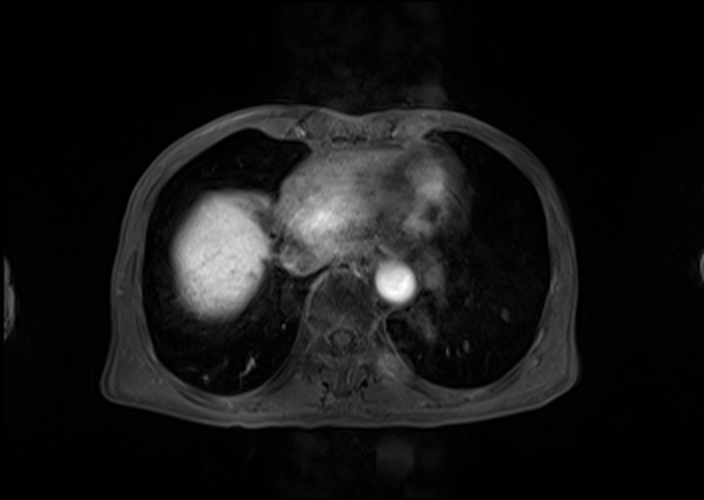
Gadoxetic acid (Gd-EOB-DTPA) enhanced liver MRI, hepatobiliary phase, axial image.
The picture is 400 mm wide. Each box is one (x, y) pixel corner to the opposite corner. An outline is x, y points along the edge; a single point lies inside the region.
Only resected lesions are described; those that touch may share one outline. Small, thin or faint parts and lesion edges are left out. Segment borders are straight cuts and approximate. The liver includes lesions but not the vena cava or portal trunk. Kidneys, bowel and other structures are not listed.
The liver is seen at outline 216,194 235,198 255,218 263,234 265,249 261,267 249,291 225,309 208,311 188,299 180,279 176,248 192,212 206,198.